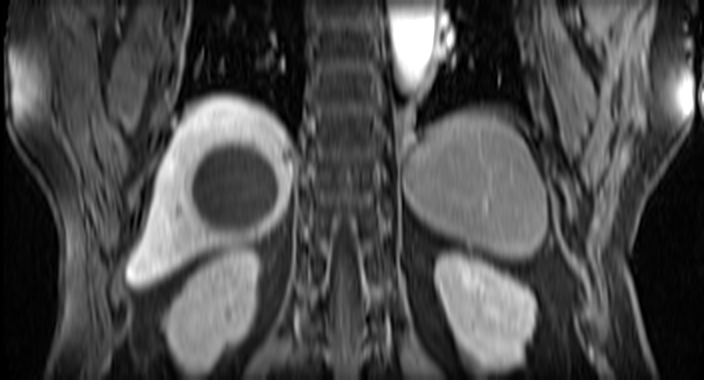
Hepatobiliary-phase MRI of the liver with Gd-EOB-DTPA, coronal reformat.
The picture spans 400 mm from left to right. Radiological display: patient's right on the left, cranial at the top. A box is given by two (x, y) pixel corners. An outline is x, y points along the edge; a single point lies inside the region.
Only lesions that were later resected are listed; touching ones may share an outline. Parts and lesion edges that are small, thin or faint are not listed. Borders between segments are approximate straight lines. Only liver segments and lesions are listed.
Segment 6: outline (153, 184) (289, 185) (289, 199) (287, 209) (281, 212) (273, 230) (262, 242) (213, 242) (210, 247) (203, 247) (192, 263) (177, 268) (168, 279) (159, 279) (148, 289) (131, 289) (126, 278) (126, 265) (150, 215). Segment 7 lies at outline (203, 100) (250, 100) (267, 116) (274, 116) (295, 154) (291, 164) (293, 172) (289, 175) (291, 183) (155, 184) (160, 164) (168, 156) (180, 122) (187, 121) (186, 112) (194, 111).